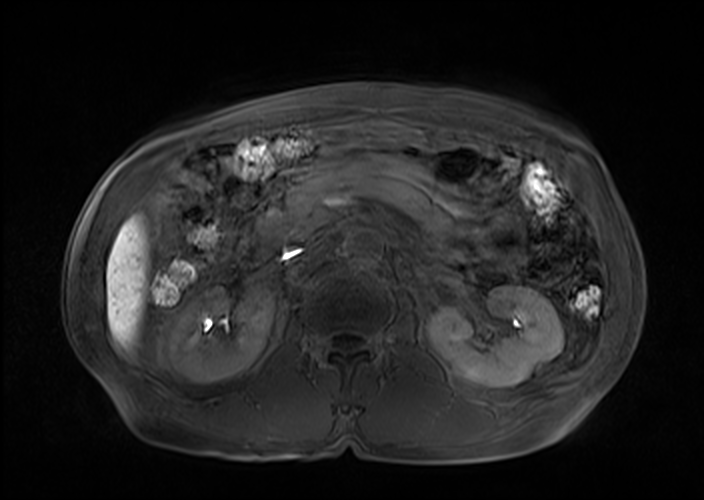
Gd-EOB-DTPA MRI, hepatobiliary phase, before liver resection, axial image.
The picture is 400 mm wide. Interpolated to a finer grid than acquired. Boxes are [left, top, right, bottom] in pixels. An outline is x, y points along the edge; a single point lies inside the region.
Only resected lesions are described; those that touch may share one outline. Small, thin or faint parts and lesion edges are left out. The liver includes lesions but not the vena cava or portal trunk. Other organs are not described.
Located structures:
- Liver: [108, 212, 147, 349]
- Right paraspinal muscle group: (289, 407)
- Left paraspinal muscle group: [354, 370, 497, 445]